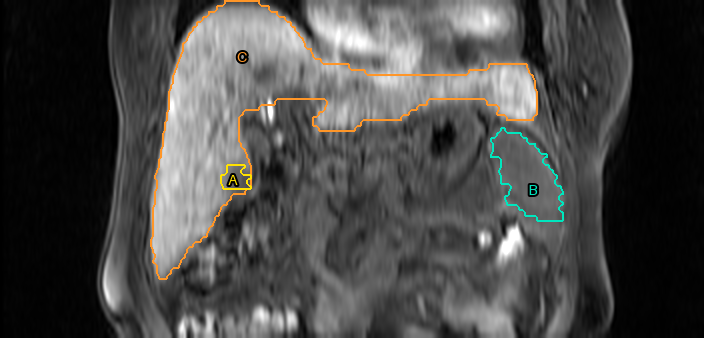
Preoperative liver MRI, hepatobiliary phase (gadoxetate), coronal reformat, with lettered outlines.
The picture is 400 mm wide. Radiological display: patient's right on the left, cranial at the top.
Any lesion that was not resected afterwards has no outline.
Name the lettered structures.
A: lesion (later resected)
B: spleen
C: liver